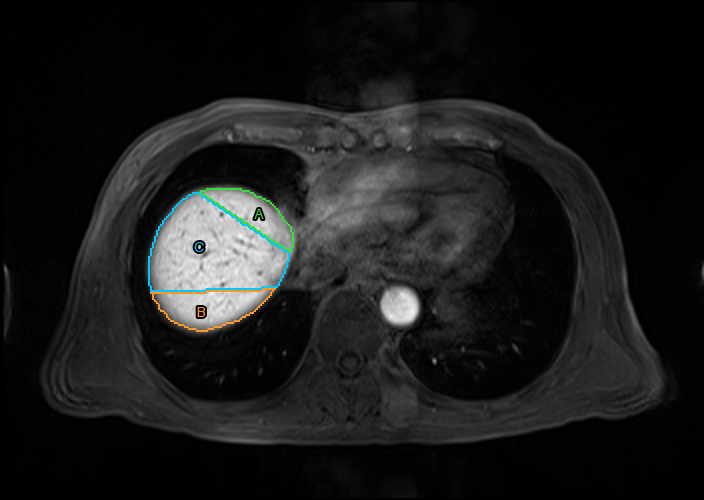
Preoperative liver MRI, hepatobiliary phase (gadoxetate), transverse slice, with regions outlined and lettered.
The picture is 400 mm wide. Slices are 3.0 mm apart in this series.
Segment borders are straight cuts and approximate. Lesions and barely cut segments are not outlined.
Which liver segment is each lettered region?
A: Couinaud segment IV
B: Couinaud segment VII
C: Couinaud segment VIII